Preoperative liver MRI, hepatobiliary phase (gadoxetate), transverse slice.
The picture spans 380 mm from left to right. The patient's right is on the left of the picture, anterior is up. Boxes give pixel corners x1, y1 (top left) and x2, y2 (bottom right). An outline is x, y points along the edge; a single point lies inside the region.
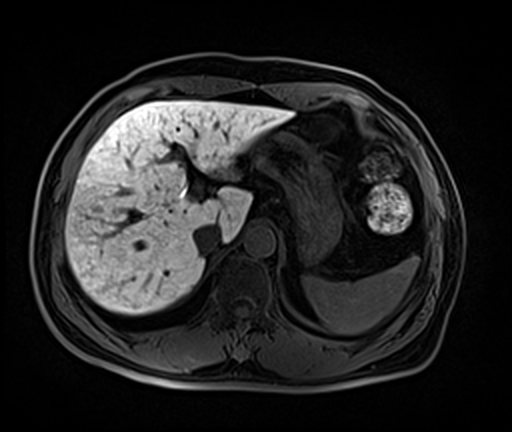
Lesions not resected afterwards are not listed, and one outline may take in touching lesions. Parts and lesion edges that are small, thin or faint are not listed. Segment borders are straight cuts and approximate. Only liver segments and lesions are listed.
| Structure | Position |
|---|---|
| segment I | outline 224,186 235,186 251,194 251,203 245,219 235,237 229,241 222,239 222,230 217,223 200,225 196,213 198,204 215,198 218,190 |
| segment III | outline 186,100 269,106 289,110 293,115 254,135 243,149 231,156 227,171 218,173 202,169 196,163 196,156 188,147 188,142 176,125 166,103 |
| segment IV | outline 154,102 167,104 177,129 187,142 186,147 179,141 170,141 167,157 183,168 183,197 190,204 197,204 195,209 162,195 90,155 96,142 118,118 134,108 |
| segment VII | outline 186,234 191,234 197,255 203,260 203,269 197,281 167,305 139,313 116,311 98,303 82,287 68,255 |
| segment VIII | outline 88,154 131,176 162,196 193,208 199,225 185,235 68,253 68,208 78,174 |